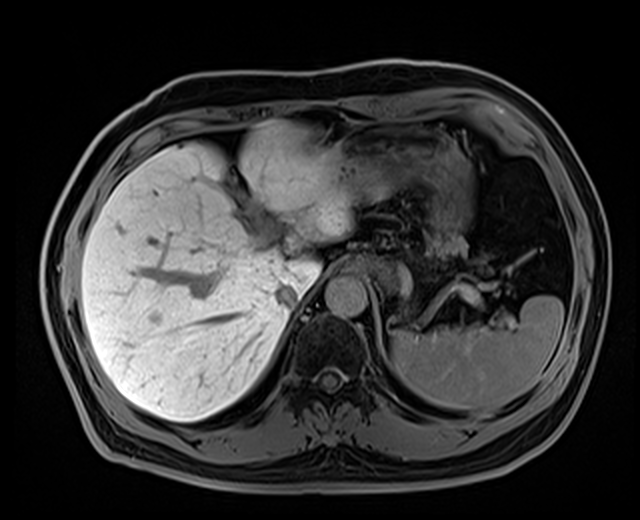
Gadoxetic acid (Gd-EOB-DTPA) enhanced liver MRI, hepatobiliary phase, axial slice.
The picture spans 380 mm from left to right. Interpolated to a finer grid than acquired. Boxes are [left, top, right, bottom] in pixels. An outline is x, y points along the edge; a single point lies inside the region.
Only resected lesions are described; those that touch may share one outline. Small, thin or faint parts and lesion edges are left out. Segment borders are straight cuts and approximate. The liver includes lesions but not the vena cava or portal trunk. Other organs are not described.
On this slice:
- Liver: [82, 144, 321, 421] and [238, 120, 351, 253]
- Spleen: [394, 296, 563, 407]
- Lesion: [148, 310, 163, 325]; located in segment VIII; 10 mm across on this slice; hypointense to the surrounding liver